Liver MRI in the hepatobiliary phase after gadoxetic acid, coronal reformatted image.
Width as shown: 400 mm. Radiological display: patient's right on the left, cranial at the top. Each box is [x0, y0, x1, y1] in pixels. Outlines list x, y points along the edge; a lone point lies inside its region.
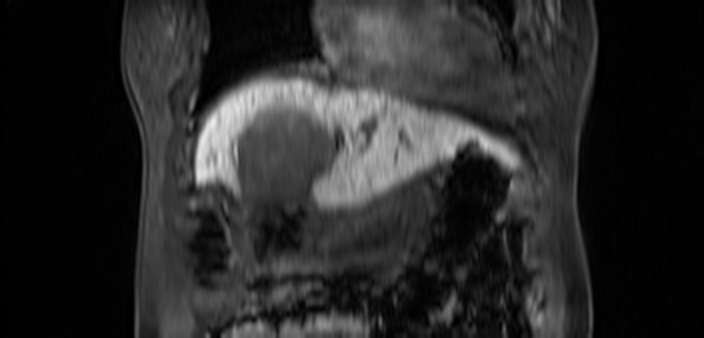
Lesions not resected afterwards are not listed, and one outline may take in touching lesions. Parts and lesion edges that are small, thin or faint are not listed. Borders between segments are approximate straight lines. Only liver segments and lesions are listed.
{"Couinaud segment II": "[338, 90, 461, 120]", "Couinaud segment III": "outline 337,121 470,121 507,143 515,162 501,163 481,142 462,142 453,157 419,168 381,194 325,210 316,204 316,186 346,141 336,131", "Couinaud segment IV": "outline 255,79 308,79 319,90 341,90 331,168 299,184 296,200 239,200 210,172 220,167 210,162 210,143 232,130 232,95", "Couinaud segment V": "outline 209,121 231,121 231,130 223,131 220,136 215,138 214,142 209,143 209,162 219,165 218,168 211,168 209,172 216,174 217,178 195,179 198,143", "Couinaud segment VIII": "[210, 95, 231, 120]", "focal liver lesion": "[228, 100, 337, 200]; in Couinaud segment IV; measuring 71 mm on this slice; hypointense relative to the liver"}